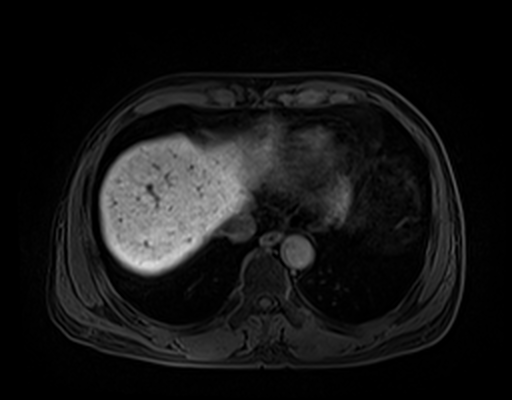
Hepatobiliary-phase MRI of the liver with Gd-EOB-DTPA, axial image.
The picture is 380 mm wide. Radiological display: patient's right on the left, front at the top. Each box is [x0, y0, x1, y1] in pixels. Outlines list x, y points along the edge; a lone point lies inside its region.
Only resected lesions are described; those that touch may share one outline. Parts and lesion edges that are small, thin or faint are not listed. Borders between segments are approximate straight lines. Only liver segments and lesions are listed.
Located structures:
- Couinaud segment II: outline 270,134 275,136 273,163 249,190 247,201 237,211 232,211 196,146 221,146 244,138 263,140 and point (339, 199)
- Couinaud segment IV: outline 178,134 193,142 201,154 231,210 225,219 216,217 118,161 124,152 142,142
- Couinaud segment VII: outline 192,240 203,241 183,259 155,273 138,271 126,265 114,253
- Couinaud segment VIII: outline 116,162 121,162 221,221 203,239 112,251 106,243 102,229 100,194 104,180
No lesion that was later resected is cut by this slice.